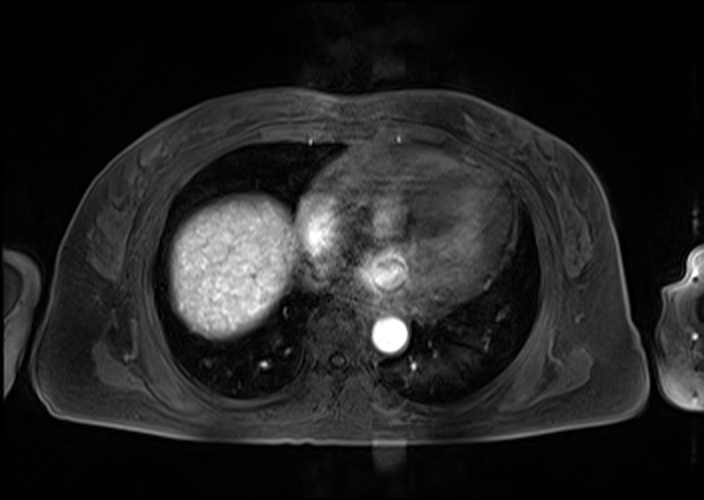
Gadoxetic acid (Gd-EOB-DTPA) enhanced liver MRI, hepatobiliary phase, axial slice.
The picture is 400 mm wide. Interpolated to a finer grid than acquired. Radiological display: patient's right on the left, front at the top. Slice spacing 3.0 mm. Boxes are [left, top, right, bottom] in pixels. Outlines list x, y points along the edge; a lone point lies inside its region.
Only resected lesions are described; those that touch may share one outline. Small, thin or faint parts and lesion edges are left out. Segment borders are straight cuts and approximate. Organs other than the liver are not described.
Couinaud segment IV is seen at (252, 224). Couinaud segment VII lies at (222, 320). Couinaud segment VIII lies at (200, 271).
No resected lesion lies on this slice.